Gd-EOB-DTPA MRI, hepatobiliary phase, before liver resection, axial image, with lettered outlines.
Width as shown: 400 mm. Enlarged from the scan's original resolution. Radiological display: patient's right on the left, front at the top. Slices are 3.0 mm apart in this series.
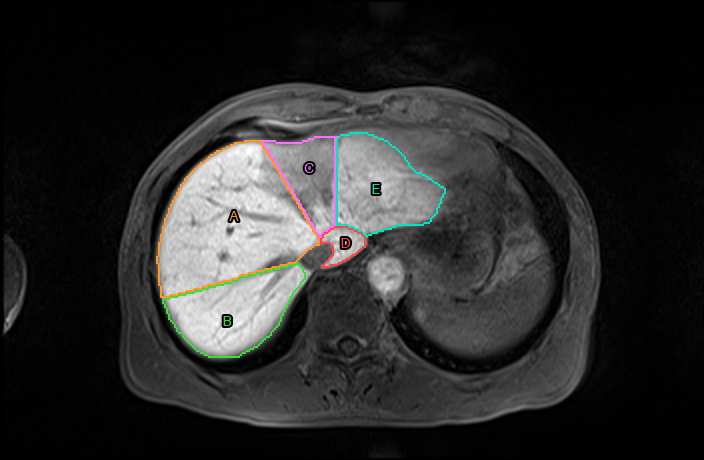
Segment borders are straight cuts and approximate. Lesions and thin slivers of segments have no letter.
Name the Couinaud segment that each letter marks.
A: segment VIII
B: segment VII
C: segment IV
D: segment I
E: segment II